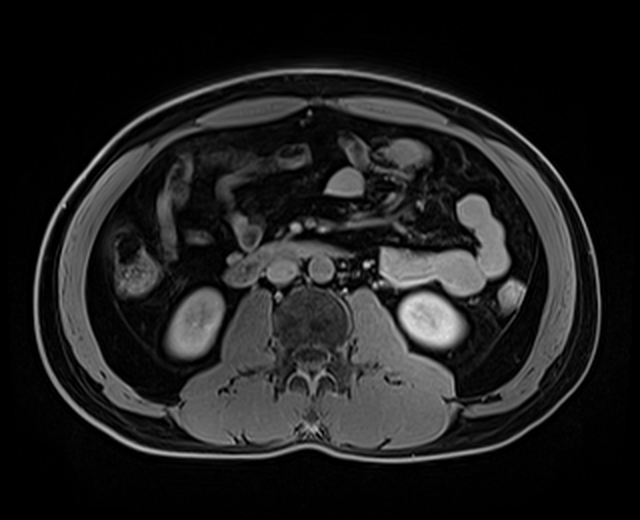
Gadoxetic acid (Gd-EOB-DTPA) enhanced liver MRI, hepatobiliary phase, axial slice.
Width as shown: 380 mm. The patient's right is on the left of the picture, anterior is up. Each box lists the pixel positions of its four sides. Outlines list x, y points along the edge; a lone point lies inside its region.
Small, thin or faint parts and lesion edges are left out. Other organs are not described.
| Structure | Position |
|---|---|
| right back muscle group (paraspinal) | outline (254, 380) (273, 384) (274, 404) (278, 394) (286, 390) (305, 396) (303, 419) (291, 435) (269, 441) (214, 443) (184, 423) (182, 408) (190, 398) (208, 392) (235, 392) |
| left back muscle group (paraspinal) | outline (364, 376) (377, 376) (390, 386) (411, 386) (437, 396) (445, 406) (443, 429) (427, 439) (403, 445) (358, 445) (332, 439) (322, 419) (322, 396) (326, 392) (337, 392) (341, 396) (345, 392) (349, 400) (352, 382) |